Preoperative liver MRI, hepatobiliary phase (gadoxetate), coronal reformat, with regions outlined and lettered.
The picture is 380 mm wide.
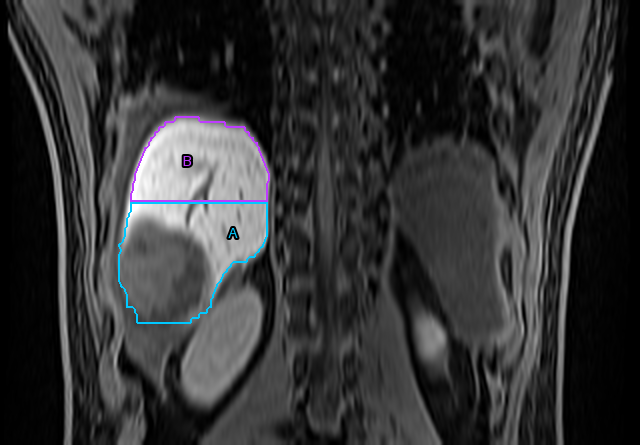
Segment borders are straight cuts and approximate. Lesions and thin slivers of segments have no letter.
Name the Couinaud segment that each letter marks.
A: segment 6
B: segment 7